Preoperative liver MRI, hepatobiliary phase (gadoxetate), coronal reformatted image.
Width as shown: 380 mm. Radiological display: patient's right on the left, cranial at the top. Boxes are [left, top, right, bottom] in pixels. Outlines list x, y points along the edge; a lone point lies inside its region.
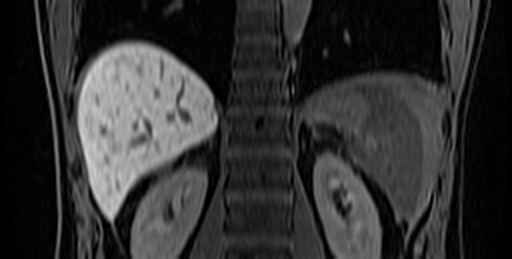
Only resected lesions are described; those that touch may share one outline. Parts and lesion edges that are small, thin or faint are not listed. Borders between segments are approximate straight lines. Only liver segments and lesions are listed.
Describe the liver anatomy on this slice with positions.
Segment VI (right posterior section, inferior) is seen at outline 77,117 217,117 217,120 213,132 208,133 204,141 178,149 173,160 156,173 141,173 127,191 119,213 111,215 115,219 111,222 94,201. Segment VII (right posterior section, superior): outline 119,40 148,40 151,45 167,49 167,55 173,61 183,61 191,69 197,69 195,75 205,82 217,116 78,116 78,98 90,61 98,59 100,49 116,45.
No lesion that was later resected is cut by this slice.